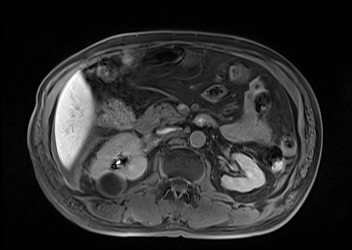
Gd-EOB-DTPA MRI, hepatobiliary phase, before liver resection, transverse slice.
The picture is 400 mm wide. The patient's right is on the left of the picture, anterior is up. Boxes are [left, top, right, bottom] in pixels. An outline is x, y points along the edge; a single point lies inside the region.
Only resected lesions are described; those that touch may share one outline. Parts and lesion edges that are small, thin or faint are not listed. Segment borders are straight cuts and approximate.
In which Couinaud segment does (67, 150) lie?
S6.
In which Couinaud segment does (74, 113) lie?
S5.
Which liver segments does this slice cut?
S5 and S6.
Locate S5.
[55, 73, 92, 140].